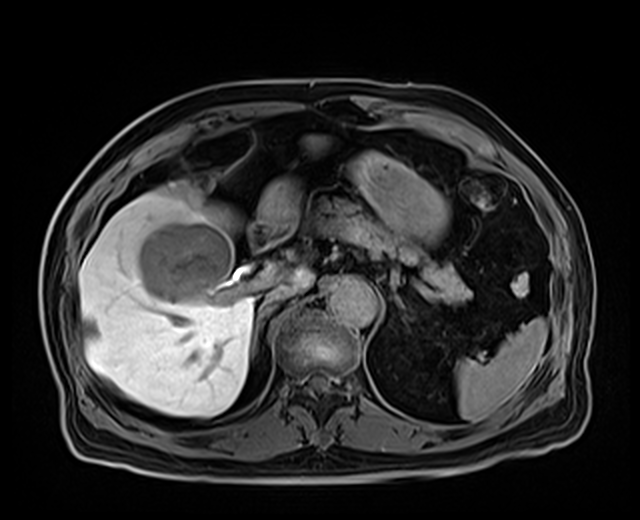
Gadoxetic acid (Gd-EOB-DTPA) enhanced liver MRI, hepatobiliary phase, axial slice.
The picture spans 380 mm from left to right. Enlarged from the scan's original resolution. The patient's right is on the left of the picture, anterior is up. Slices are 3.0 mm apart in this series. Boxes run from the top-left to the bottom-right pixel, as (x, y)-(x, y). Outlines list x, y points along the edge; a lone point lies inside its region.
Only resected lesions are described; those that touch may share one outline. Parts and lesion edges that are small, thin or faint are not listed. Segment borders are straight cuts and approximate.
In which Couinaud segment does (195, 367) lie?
Couinaud segment VI.
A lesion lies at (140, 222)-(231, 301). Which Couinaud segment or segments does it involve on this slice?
Couinaud segment V.
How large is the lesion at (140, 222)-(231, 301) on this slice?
About 57 mm.
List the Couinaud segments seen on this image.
Couinaud segments I, IV, V and VI.
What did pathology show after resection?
Hepatocellular carcinoma.